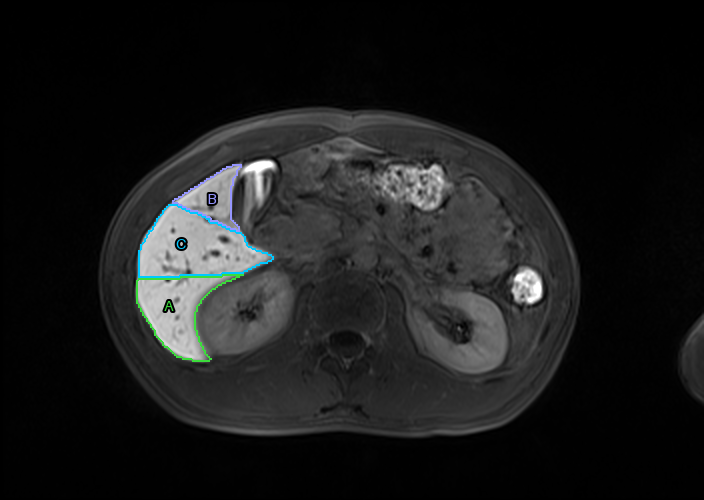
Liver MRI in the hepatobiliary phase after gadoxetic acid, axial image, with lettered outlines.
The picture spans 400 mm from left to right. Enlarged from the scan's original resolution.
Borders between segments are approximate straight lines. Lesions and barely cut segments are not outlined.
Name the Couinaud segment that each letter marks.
A: segment 6
B: segment 4
C: segment 5